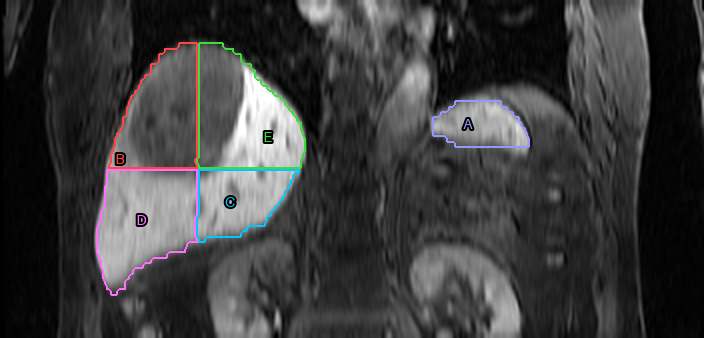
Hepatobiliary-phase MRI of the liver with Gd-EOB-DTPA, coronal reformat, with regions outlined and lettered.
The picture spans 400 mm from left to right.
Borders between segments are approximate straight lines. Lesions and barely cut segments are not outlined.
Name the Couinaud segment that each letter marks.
A: S2
B: S8
C: S6
D: S5
E: S7